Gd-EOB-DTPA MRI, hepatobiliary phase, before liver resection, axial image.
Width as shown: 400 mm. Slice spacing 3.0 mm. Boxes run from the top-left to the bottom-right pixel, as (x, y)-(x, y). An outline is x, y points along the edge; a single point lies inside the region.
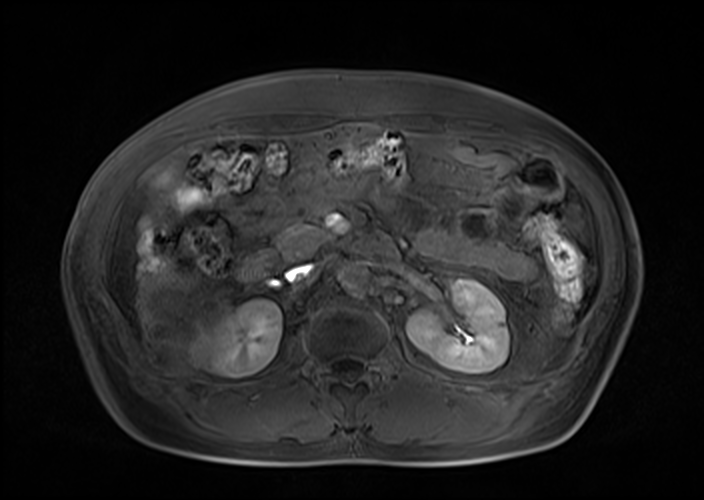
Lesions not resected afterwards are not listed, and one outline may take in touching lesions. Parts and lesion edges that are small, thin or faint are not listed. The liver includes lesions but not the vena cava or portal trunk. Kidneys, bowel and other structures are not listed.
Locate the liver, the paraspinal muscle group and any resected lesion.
The liver lies at (171, 313). The right paraspinal muscle group is seen at (200, 380)-(345, 441). The left paraspinal muscle group is seen at (360, 380)-(509, 443). The hepatic lesion is seen at (138, 272)-(221, 341), longest diameter 50 mm here, hypointense relative to the liver.